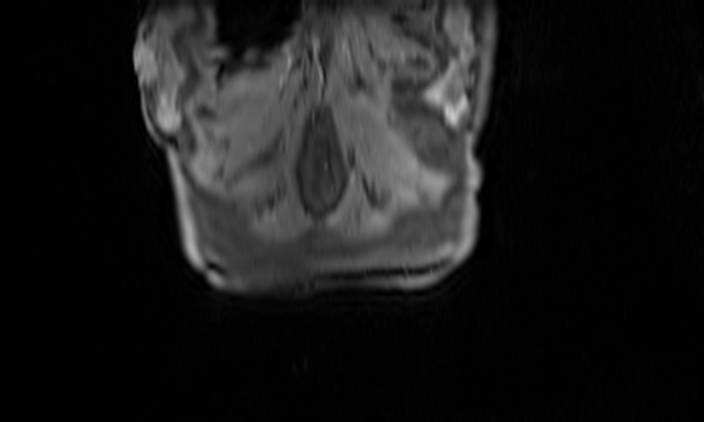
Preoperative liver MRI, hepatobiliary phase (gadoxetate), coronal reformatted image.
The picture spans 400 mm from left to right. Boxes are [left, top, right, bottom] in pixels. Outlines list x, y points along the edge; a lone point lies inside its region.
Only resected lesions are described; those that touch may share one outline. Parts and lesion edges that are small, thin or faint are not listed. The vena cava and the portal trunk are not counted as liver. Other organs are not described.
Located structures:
- Liver: (242, 81)